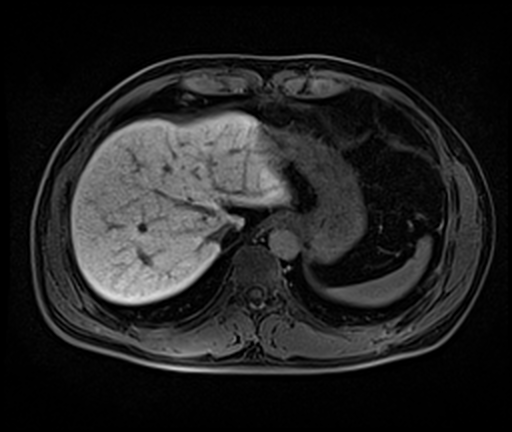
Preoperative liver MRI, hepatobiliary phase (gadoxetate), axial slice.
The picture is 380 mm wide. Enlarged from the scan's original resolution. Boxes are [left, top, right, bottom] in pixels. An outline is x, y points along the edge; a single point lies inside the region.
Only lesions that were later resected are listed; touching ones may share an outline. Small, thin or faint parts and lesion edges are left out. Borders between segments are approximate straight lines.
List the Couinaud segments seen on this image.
Segments 1, 2, 4, 7 and 8.
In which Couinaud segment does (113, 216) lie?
Segment 8.
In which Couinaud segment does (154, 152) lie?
Segment 4.